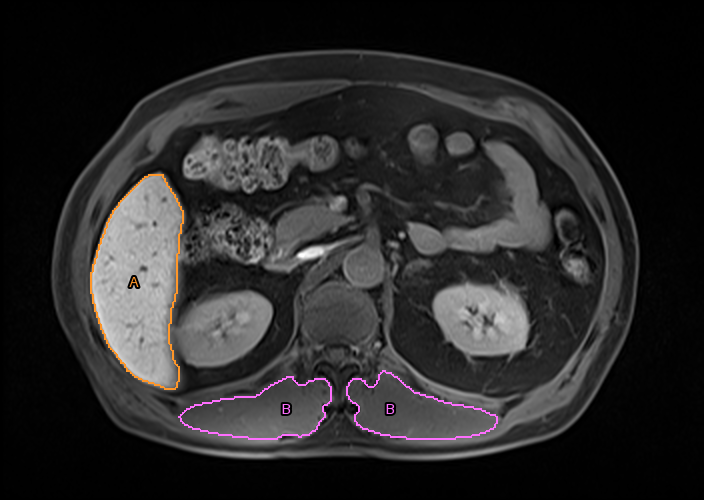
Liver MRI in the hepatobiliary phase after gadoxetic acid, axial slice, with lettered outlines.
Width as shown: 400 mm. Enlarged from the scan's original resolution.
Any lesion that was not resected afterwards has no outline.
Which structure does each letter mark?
A: liver
B: paraspinal musculature